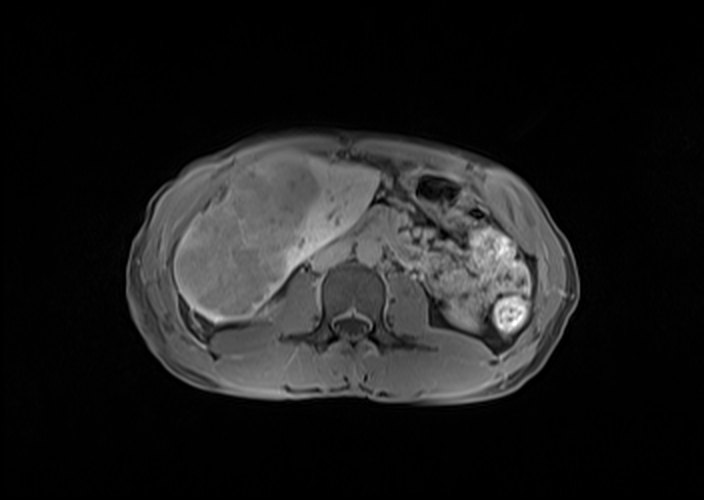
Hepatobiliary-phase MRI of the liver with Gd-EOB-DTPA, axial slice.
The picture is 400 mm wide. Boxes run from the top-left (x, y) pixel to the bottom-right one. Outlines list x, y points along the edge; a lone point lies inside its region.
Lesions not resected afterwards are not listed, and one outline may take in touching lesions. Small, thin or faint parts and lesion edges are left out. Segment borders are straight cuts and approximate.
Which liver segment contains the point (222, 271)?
S6.
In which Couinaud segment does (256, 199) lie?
S5.
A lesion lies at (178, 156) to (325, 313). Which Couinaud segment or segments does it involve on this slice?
S4, S5 and S6.
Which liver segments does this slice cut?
S4, S5 and S6.
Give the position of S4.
Outline 274,150 311,152 326,162 379,170 381,177 369,207 337,237 324,243 264,157.
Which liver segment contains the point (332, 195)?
S4.